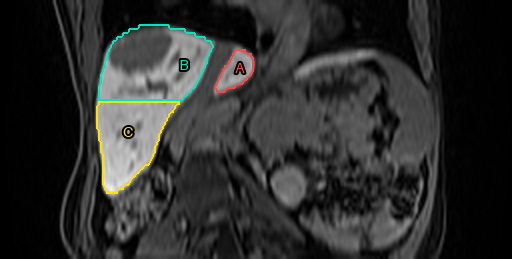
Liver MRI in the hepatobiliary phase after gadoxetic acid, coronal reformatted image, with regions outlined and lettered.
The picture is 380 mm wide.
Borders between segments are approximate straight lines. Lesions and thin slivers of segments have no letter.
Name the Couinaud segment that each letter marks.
A: segment 1
B: segment 7
C: segment 6